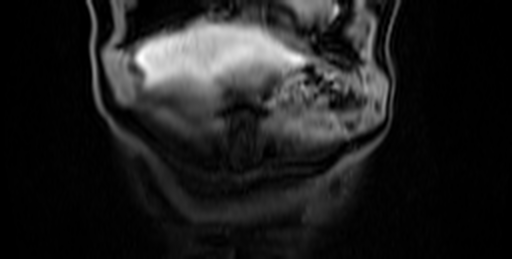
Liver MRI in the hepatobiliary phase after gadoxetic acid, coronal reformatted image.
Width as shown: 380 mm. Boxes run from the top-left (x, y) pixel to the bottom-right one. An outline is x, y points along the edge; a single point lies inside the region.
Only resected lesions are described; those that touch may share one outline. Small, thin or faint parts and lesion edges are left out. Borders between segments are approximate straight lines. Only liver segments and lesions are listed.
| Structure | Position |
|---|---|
| segment II | (230, 44) |
| segment III | (205, 77) |
| segment IV | (176, 55) |
No resected lesion lies on this slice.